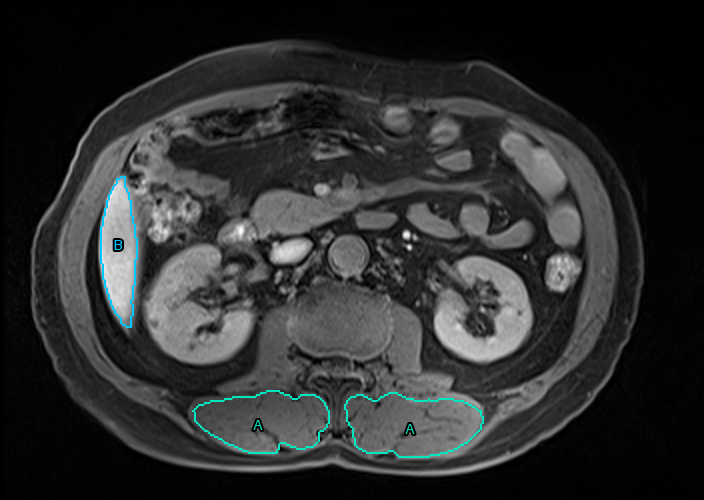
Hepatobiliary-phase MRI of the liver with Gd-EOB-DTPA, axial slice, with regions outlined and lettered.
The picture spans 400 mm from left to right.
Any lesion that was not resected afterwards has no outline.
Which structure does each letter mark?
A: paraspinal muscle group
B: liver